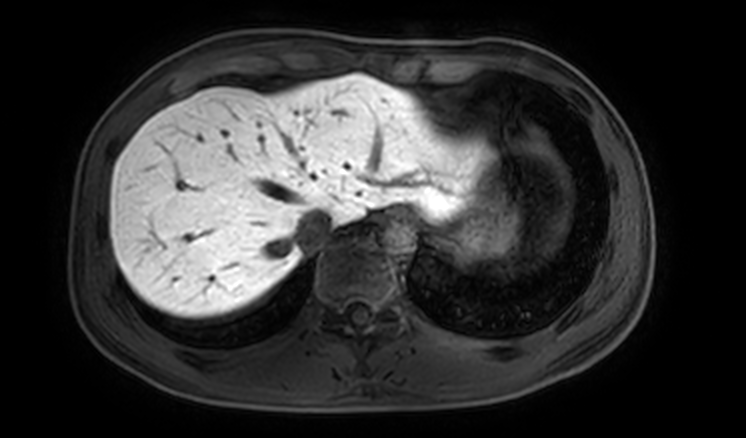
Hepatobiliary-phase MRI of the liver with Gd-EOB-DTPA, axial slice.
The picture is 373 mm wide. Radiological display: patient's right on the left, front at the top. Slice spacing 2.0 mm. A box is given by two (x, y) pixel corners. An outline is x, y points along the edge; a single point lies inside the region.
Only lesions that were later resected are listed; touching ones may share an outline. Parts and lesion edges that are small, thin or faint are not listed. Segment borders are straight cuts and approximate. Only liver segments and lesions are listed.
Couinaud segment I is seen at outline (330, 196) (347, 196) (355, 198) (358, 202) (365, 202) (369, 208) (367, 217) (361, 221) (334, 225) (332, 216) (320, 207) (320, 204). Couinaud segment II occupies outline (356, 72) (413, 92) (440, 134) (460, 142) (477, 138) (497, 152) (477, 172) (473, 201) (457, 221) (434, 225) (411, 205) (370, 209) (347, 195) (330, 195) (316, 207) (298, 88). Couinaud segment IV occupies outline (210, 86) (245, 86) (262, 96) (297, 90) (315, 209) (310, 211) (158, 113). Couinaud segment VII is seen at outline (296, 244) (303, 250) (297, 269) (288, 271) (263, 297) (217, 317) (184, 317) (164, 311) (134, 293) (126, 281). Couinaud segment VIII lies at outline (156, 112) (305, 206) (309, 211) (297, 226) (297, 243) (126, 279) (114, 237) (116, 164) (138, 130).
This slice passes through no resected lesion.